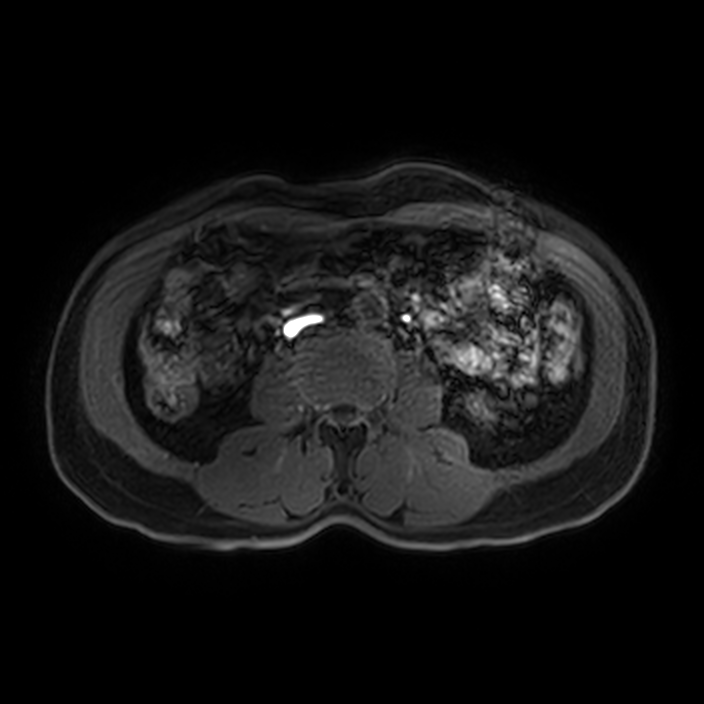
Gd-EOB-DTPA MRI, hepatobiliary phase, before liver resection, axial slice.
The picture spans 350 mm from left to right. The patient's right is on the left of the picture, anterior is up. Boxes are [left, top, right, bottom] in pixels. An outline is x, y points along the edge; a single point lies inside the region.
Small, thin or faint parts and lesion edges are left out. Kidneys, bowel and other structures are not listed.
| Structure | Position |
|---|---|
| right back muscle group (paraspinal) | [198, 432, 333, 517] |
| left back muscle group (paraspinal) | [360, 436, 497, 527] |